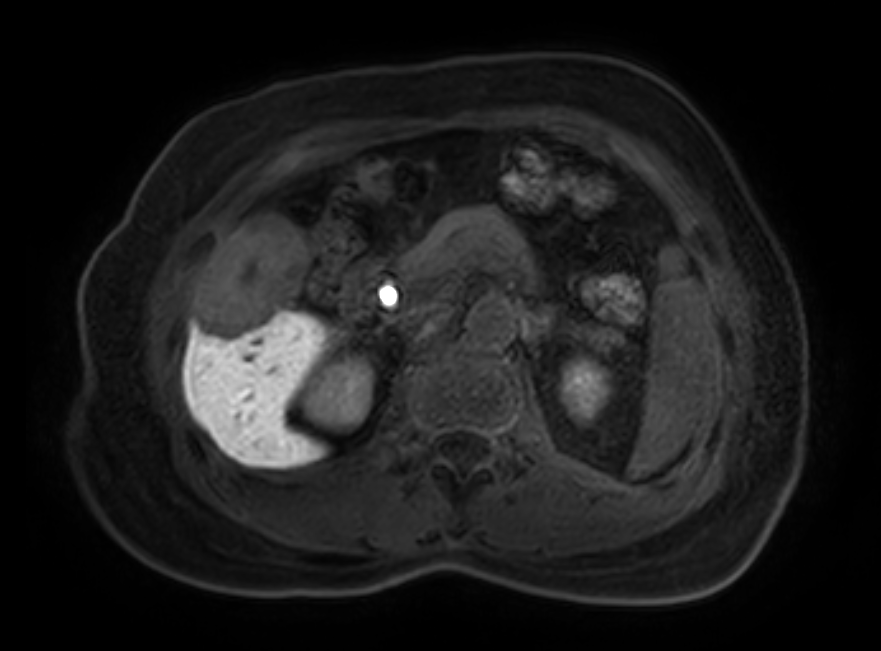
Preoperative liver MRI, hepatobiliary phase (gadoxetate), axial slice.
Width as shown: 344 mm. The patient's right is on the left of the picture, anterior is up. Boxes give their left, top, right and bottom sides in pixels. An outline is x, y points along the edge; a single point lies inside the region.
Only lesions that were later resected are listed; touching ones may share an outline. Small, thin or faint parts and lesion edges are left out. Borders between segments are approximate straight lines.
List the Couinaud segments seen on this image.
Segments V and VI.
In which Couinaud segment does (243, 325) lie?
Segment V (right anterior section, inferior).
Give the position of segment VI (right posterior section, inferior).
Outline (306, 364) (283, 412) (285, 426) (319, 450) (305, 462) (274, 467) (239, 461) (219, 446) (186, 398) (186, 388).
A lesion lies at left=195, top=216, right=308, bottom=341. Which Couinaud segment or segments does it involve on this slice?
Segment V.
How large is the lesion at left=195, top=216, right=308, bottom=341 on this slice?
About 56 mm.
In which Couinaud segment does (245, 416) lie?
Segment VI (right posterior section, inferior).
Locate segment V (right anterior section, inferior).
Outline (267, 216) (288, 219) (303, 237) (308, 265) (302, 295) (291, 312) (313, 314) (326, 328) (326, 341) (310, 363) (184, 388) (196, 288) (231, 235) (243, 223).